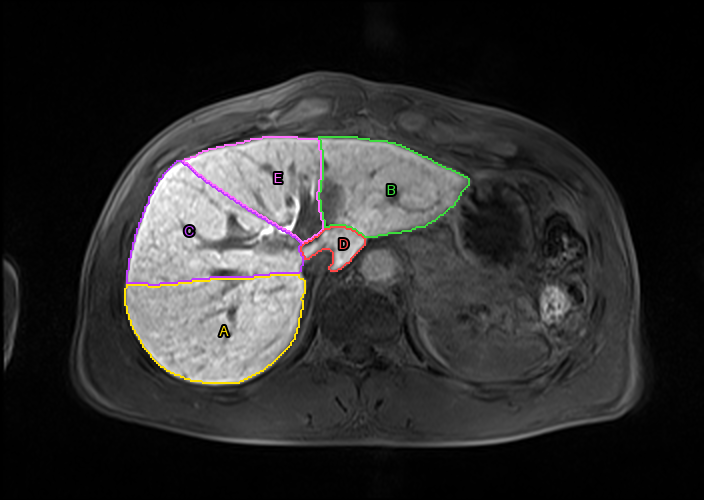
Liver MRI in the hepatobiliary phase after gadoxetic acid, axial slice, with regions outlined and lettered.
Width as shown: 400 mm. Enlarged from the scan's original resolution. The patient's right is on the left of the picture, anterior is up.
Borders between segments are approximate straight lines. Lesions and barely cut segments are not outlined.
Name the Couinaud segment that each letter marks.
A: segment VII
B: segment II
C: segment VIII
D: segment I
E: segment IV